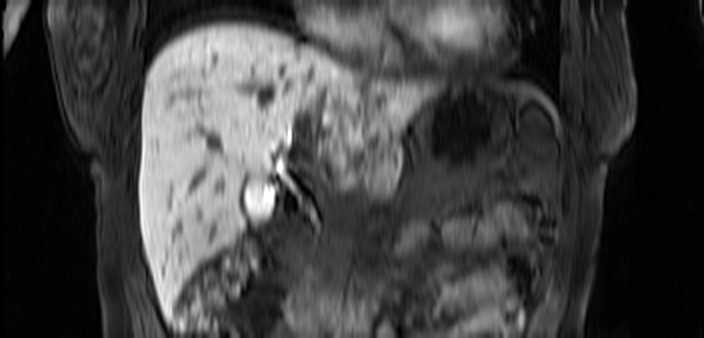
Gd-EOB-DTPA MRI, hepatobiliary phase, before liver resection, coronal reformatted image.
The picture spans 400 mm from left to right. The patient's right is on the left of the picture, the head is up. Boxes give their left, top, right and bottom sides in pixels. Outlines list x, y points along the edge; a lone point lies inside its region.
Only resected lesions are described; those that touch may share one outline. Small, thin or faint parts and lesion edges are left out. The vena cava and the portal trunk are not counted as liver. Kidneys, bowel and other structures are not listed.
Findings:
- Liver: outline (215, 16) (270, 21) (283, 37) (308, 42) (367, 79) (441, 93) (401, 133) (403, 178) (382, 200) (364, 194) (361, 179) (331, 179) (308, 126) (291, 138) (288, 163) (273, 157) (268, 173) (247, 173) (237, 202) (245, 230) (191, 270) (168, 326) (140, 230) (142, 96) (160, 48) (185, 26)
- Spleen: left=520, top=106, right=557, bottom=173
- Lesion: left=310, top=79, right=415, bottom=194; longest diameter 74 mm here